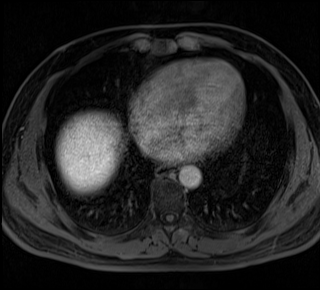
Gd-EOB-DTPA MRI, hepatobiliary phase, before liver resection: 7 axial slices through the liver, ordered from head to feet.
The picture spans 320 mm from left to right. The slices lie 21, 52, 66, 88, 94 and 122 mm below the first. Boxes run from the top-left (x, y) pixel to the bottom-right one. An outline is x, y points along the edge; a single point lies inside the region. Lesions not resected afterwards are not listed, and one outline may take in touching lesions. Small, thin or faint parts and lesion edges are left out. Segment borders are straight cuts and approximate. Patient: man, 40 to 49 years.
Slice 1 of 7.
Shows S4, S7 and S8.
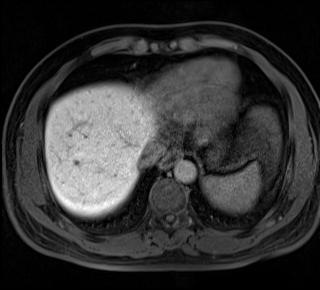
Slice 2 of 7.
Shows S2, S4, S7 and S8.
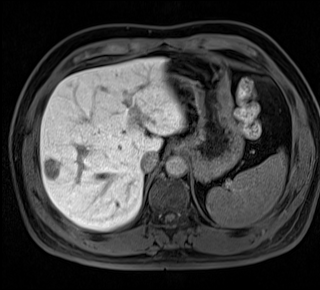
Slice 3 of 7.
Shows S1, S2, S4, S7 and S8. Lesion at (43, 156) to (62, 180), in S8, 26 mm across on this slice, darker than the surrounding parenchyma.
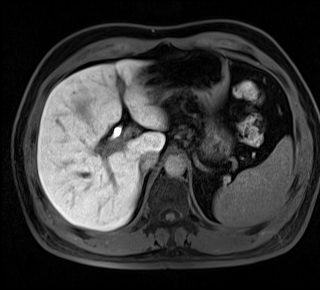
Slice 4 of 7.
Shows S1, S3, S4, S5 and S6.
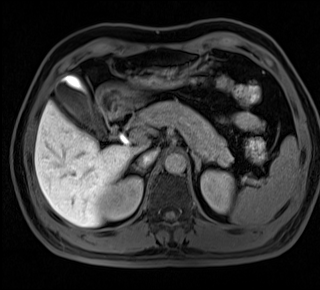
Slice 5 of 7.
Shows S5 and S6.
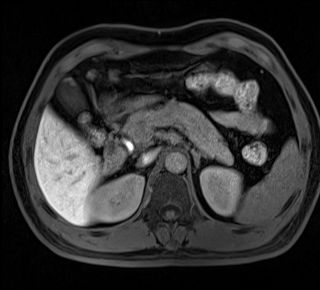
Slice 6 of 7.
Shows S5 and S6.
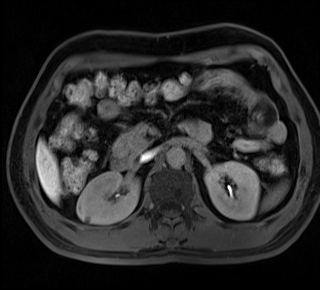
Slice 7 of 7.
Shows the liver.
Impression: lesion in S8, up to 26 mm across; later resected. Histology of the resected specimen: hepatocellular carcinoma.